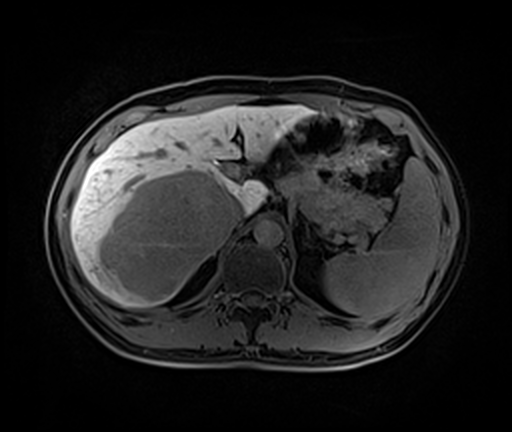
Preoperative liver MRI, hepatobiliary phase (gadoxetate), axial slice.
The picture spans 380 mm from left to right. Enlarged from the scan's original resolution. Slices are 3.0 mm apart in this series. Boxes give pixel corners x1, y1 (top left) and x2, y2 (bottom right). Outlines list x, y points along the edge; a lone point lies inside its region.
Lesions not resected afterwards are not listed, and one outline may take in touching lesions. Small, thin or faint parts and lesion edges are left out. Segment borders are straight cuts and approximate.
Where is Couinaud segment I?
Outline 224,178 236,184 243,184 248,180 261,182 267,190 265,199 257,209 254,209 251,213 246,213 242,204 224,185 222,181.
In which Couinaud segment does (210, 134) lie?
Couinaud segment IV.
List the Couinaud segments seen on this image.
Couinaud segments I, III, IV, VII and VIII.
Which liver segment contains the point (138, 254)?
Couinaud segment VII.
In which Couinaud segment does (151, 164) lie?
Couinaud segment VIII.
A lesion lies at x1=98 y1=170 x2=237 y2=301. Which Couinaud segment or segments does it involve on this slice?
Couinaud segment VII with extension into Couinaud segment VIII.
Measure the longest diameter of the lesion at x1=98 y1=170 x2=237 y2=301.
About 110 mm.
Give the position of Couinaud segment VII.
Outline 78,198 172,208 207,208 212,212 237,214 237,225 221,242 217,251 177,293 172,293 153,305 122,305 98,289 82,269 72,239 72,214.
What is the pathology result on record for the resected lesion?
Hepatocellular carcinoma.